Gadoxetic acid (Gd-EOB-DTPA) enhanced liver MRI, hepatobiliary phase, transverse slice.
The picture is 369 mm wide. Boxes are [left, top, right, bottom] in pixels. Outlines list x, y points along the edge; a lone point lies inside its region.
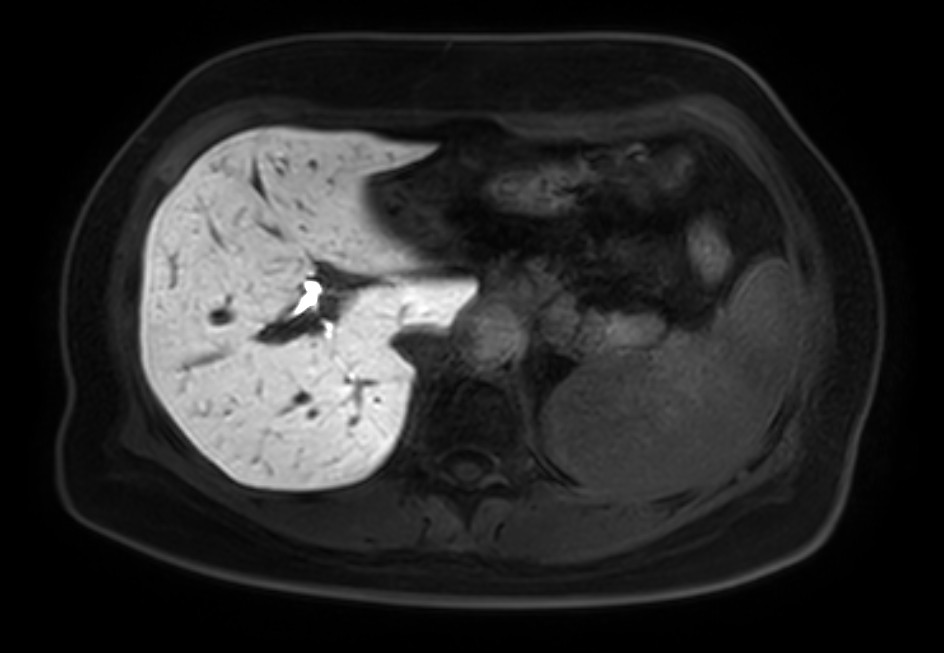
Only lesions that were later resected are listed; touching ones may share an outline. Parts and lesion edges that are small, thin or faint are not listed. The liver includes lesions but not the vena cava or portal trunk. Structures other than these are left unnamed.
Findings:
- Liver: outline 274,127 429,151 362,186 367,219 400,263 350,272 312,256 284,316 256,329 259,343 283,347 340,320 357,289 477,281 449,323 408,321 383,341 411,375 379,462 311,486 260,486 221,469 155,388 142,351 146,253 161,204 209,150
- Spleen: outline 768,259 790,279 791,353 783,389 756,437 721,468 655,491 595,485 567,469 546,431 547,407 562,384 585,366 639,373 667,364 675,352 710,336 741,279
- Right paraspinal musculature: outline 391,481 402,483 404,505 425,508 429,498 441,498 459,518 457,535 445,542 429,542 421,535 419,543 402,546 372,539 357,543 282,525 260,511 266,502 340,508
- Left paraspinal musculature: outline 533,494 583,514 602,510 664,515 634,540 576,556 515,556 498,543 484,541 474,529 472,515 485,497 524,499
No lesion that was later resected is cut by this slice.